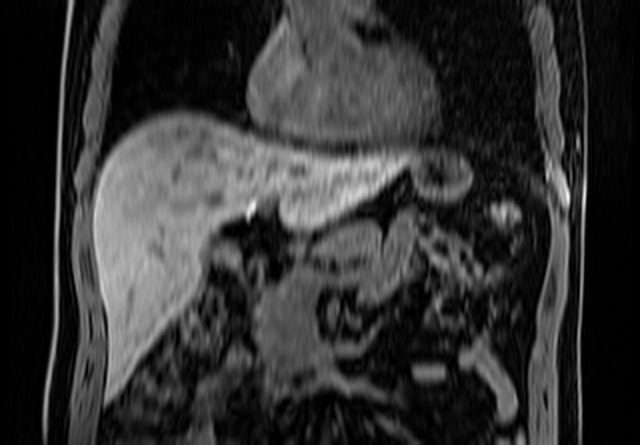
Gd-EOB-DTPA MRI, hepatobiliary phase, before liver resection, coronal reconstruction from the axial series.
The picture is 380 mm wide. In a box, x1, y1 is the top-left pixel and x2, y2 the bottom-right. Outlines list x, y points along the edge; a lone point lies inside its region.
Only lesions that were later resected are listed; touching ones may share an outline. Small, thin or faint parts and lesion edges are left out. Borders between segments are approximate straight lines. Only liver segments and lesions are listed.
S2: outline 292,152 310,152 313,157 368,157 371,152 412,152 413,155 372,196 355,201 347,211 280,211 280,198 290,175. S3 is seen at outline 280,212 340,212 341,216 333,216 322,227 287,227. S4 lies at outline 220,126 232,126 243,137 255,137 257,142 265,142 267,147 291,152 289,175 280,197 275,196 272,201 257,201 253,211 233,216 231,221 224,221 222,216 224,153. S5 occupies outline 94,238 207,238 199,254 201,271 193,297 167,319 111,398 106,398 108,314 98,276. S8 occupies outline 171,111 194,111 197,116 214,116 219,122 223,153 223,221 217,231 210,237 94,237 96,193 110,153 135,126 151,121 153,116 168,116. The hepatic lesion is seen at box x1=174 y1=121 x2=187 y2=141 and outline 207,126 211,127 213,135 205,145 215,147 219,160 209,161 203,156 200,161 195,161 192,156 185,156 184,153 194,145 196,132 205,131, in S8, longest diameter 23 mm here (largest piece), hypointense to the surrounding liver.